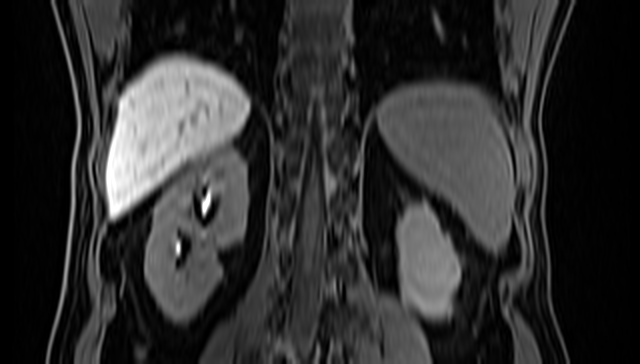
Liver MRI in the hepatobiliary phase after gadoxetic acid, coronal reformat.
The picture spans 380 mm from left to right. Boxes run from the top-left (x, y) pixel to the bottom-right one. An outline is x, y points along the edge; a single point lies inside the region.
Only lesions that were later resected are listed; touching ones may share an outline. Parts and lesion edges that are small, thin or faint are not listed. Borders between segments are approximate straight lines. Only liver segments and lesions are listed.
Segment VI: outline 116,126 244,126 245,130 239,130 224,146 210,146 208,151 193,156 184,166 179,166 170,176 159,181 130,211 110,221 106,216 106,168. Segment VII occupies outline 159,61 196,61 199,66 212,66 215,71 230,76 233,84 245,92 247,125 116,125 120,102 128,94 128,87 141,71 156,66.
No lesion that was later resected is cut by this slice.